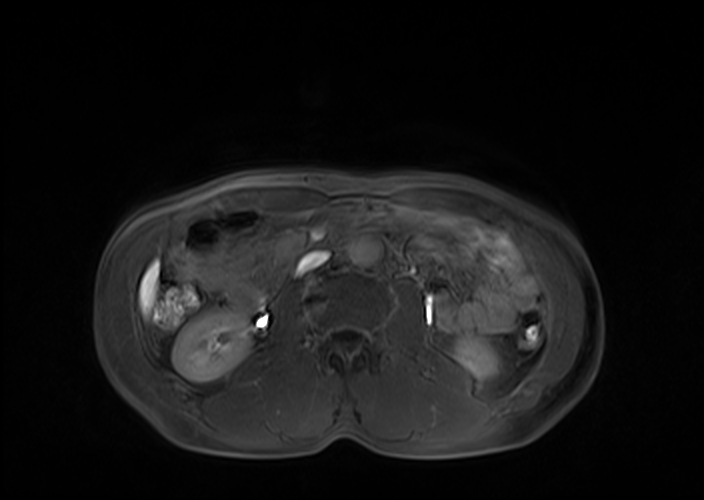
Hepatobiliary-phase MRI of the liver with Gd-EOB-DTPA, axial image.
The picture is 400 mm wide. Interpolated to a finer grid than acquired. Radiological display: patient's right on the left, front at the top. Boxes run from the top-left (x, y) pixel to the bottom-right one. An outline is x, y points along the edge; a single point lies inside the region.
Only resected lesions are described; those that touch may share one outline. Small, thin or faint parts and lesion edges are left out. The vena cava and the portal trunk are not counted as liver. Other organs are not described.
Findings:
- Liver: outline 154,260 159,262 159,273 157,274 157,283 155,284 155,289 153,290 153,303 151,304 149,311 144,313 142,311 142,306 140,305 140,282 142,281 148,266
- Right paraspinal muscle group: (298, 401)
- Left paraspinal muscle group: outline 382,362 419,370 426,382 479,398 485,406 481,425 457,439 426,439 419,433 388,437 370,431 362,425 354,376 371,372
This slice passes through no resected lesion.